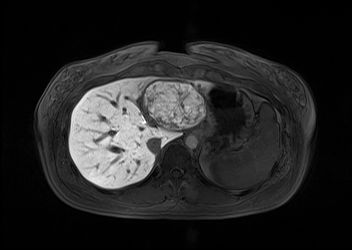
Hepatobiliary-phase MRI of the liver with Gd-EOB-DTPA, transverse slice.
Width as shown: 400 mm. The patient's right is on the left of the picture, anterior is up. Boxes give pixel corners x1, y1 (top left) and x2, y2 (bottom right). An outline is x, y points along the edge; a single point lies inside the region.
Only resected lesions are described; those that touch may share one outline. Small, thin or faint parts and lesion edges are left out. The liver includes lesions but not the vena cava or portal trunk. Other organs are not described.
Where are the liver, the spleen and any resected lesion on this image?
The liver occupies outline 139,77 163,77 212,83 212,86 203,96 203,100 206,103 205,117 194,127 173,130 182,132 182,134 170,140 162,147 160,137 147,139 146,147 155,155 155,159 146,176 123,187 104,188 86,179 72,159 69,152 71,115 78,101 92,88 121,79. The spleen is seen at outline 264,105 267,105 272,120 276,124 277,152 275,160 268,172 256,182 249,185 228,185 215,174 214,162 235,159 238,155 248,152 258,135 258,126 260,125. The focal liver lesion is seen at outline 158,80 192,85 193,88 206,103 205,117 203,117 194,127 183,128 180,130 172,130 160,124 157,120 152,117 143,104 144,90 151,83, longest diameter 77 mm here.